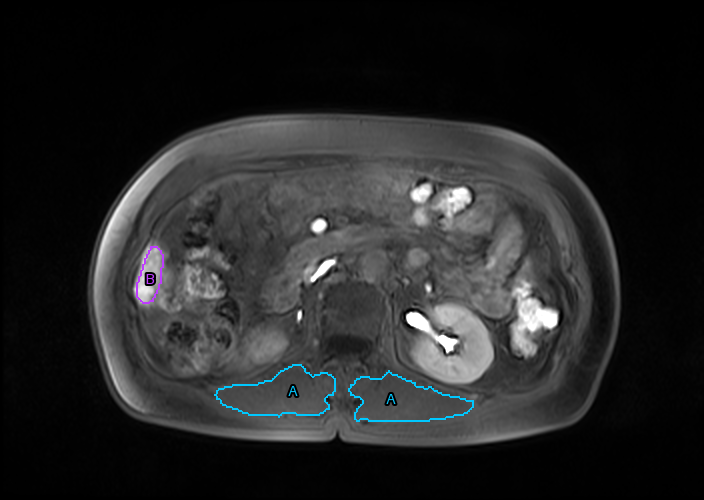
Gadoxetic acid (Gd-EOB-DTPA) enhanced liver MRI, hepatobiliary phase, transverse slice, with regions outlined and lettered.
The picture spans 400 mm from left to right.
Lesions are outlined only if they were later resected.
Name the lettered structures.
A: back muscle group (paraspinal)
B: liver